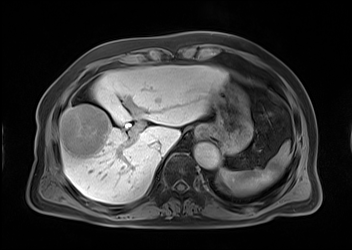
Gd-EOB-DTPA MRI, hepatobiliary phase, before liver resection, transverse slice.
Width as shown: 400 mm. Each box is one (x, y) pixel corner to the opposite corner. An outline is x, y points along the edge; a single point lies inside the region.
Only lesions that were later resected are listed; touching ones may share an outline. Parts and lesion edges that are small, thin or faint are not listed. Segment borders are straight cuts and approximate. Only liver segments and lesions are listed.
{"Couinaud segment I": "outline 148,126 164,126 177,129 180,131 180,134 172,146 162,155 161,143 156,140 149,141 143,134 144,130", "Couinaud segment III": "outline 186,65 203,65 218,68 227,73 227,78 217,89 209,95 202,115 181,126 158,124 146,119 144,114 148,111 137,105 130,97 123,98 105,72 109,70 127,67", "Couinaud segment IV": "outline 103,71 123,99 120,104 129,117 120,125 117,125 112,115 94,99 90,92 90,86 101,75", "Couinaud segment VII": "outline 150,151 160,154 160,158 153,170 150,183 145,191 133,200 124,203 109,203 95,200 83,195 70,181 69,177 71,176 97,169 108,164", "Couinaud segment VIII": "outline 80,105 90,105 103,111 108,117 111,125 126,134 127,140 130,142 141,132 145,138 150,142 152,150 67,177 62,167 61,146 58,134 59,118 67,109", "lesion": "outline 79,107 97,109 104,115 107,123 107,135 104,144 92,155 79,159 73,158 64,152 58,134 58,126 61,117 67,111; located in Couinaud segment VIII; measuring 63 mm on this slice; hypointense relative to the liver"}